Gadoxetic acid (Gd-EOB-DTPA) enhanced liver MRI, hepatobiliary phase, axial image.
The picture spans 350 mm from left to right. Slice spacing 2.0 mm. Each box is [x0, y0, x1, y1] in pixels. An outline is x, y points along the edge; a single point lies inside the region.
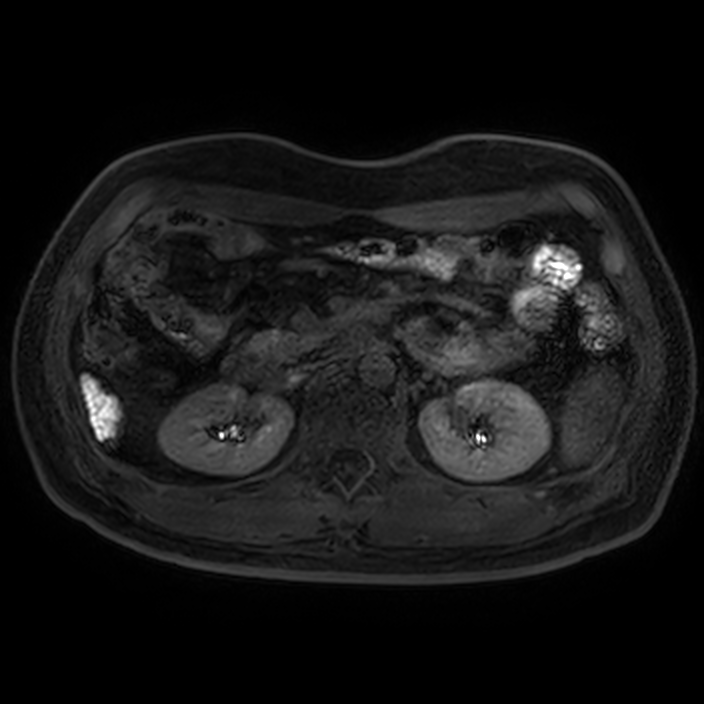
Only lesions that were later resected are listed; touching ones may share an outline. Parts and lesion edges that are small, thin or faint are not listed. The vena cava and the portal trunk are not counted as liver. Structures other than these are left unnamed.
The liver lies at [82, 374, 117, 441]. The spleen occupies [562, 374, 613, 463]. The right back muscle group (paraspinal) occupies [138, 476, 339, 537]. The left back muscle group (paraspinal) lies at [350, 478, 549, 545].
No lesion that was later resected is cut by this slice.